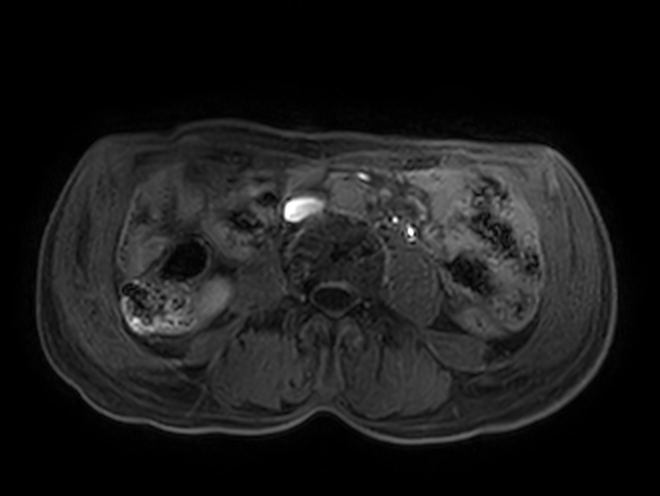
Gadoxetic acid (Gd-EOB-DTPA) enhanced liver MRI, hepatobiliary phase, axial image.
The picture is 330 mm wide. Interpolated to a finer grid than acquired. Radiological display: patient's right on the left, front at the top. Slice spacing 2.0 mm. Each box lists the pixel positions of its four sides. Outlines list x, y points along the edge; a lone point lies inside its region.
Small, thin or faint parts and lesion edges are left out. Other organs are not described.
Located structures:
- Right paraspinal muscle group: left=214, top=330, right=307, bottom=409
- Left paraspinal muscle group: left=350, top=346, right=447, bottom=415